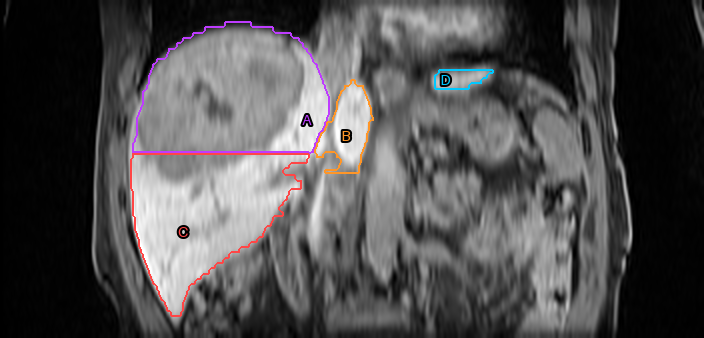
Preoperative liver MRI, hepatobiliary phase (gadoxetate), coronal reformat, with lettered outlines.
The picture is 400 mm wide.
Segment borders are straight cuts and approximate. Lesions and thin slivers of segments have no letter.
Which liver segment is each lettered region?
A: segment 8
B: segment 1
C: segment 5
D: segment 2